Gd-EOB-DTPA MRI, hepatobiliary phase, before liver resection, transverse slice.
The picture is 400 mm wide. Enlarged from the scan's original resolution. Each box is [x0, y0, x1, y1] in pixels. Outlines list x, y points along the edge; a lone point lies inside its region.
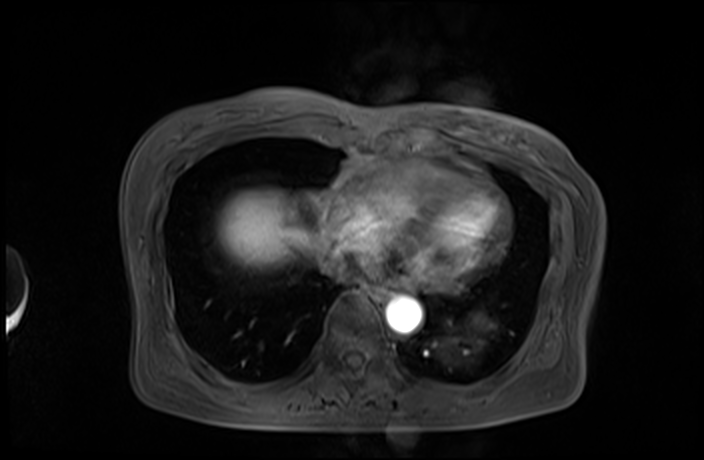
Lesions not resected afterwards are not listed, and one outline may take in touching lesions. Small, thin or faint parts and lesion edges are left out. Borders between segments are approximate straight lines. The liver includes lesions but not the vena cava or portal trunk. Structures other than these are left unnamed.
On this slice:
- Liver: [216, 190, 299, 269]
No resected lesion lies on this slice.